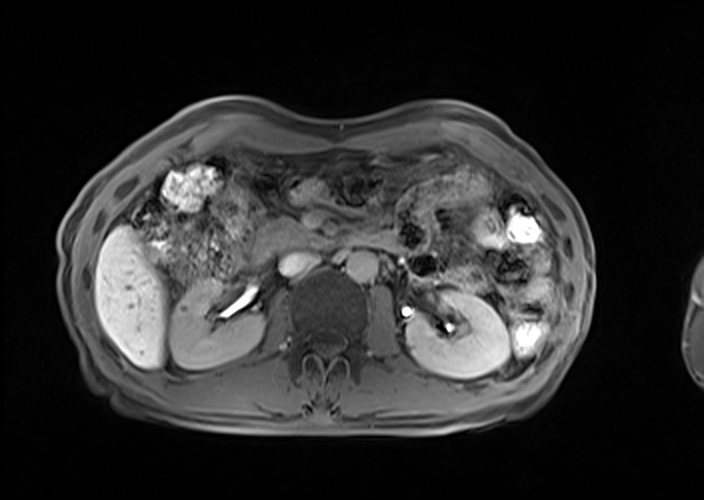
Gd-EOB-DTPA MRI, hepatobiliary phase, before liver resection, transverse slice.
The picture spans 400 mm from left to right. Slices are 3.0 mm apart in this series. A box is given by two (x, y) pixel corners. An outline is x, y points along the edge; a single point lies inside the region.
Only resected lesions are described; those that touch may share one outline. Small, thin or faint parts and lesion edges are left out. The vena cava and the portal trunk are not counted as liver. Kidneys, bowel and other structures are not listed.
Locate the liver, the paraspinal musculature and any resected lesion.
The liver is seen at outline (120, 224) (131, 226) (157, 276) (157, 283) (161, 284) (161, 367) (138, 367) (118, 349) (98, 317) (96, 264) (104, 240). The right paraspinal musculature is seen at outline (268, 362) (285, 366) (292, 376) (309, 372) (317, 378) (315, 397) (299, 415) (228, 413) (192, 407) (178, 401) (174, 395) (178, 386). The left paraspinal musculature lies at outline (368, 368) (411, 374) (412, 378) (461, 388) (467, 392) (467, 401) (461, 407) (425, 415) (340, 415) (330, 399) (330, 382) (338, 376) (357, 378).